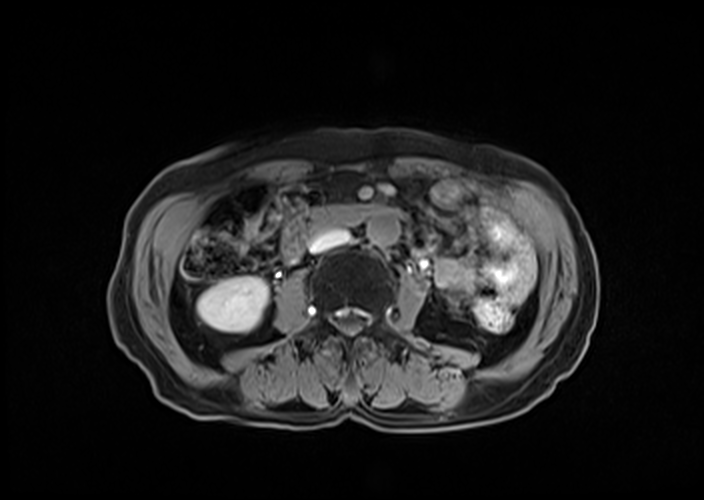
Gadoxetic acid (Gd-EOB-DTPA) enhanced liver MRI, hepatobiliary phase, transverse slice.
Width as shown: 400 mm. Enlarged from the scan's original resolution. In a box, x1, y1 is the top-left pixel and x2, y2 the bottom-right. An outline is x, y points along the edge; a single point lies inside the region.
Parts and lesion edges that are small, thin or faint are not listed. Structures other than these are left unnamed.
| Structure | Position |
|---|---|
| right paraspinal muscle group | x1=240 y1=346 x2=337 y2=409 |
| left paraspinal muscle group | x1=364 y1=352 x2=465 y2=407 |